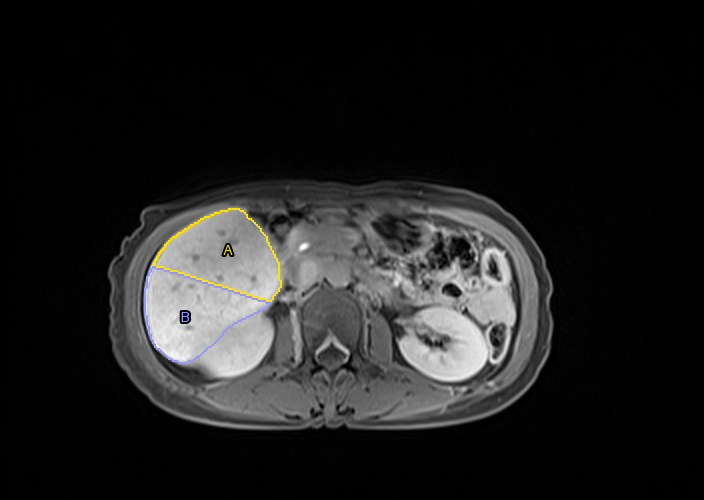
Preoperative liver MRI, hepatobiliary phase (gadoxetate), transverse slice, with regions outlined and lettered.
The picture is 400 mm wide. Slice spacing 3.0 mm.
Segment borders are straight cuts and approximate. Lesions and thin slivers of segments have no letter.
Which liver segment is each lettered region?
A: segment V (right anterior section, inferior)
B: segment VI (right posterior section, inferior)